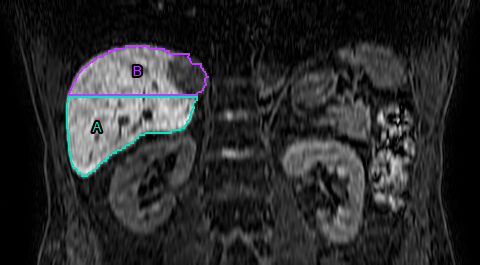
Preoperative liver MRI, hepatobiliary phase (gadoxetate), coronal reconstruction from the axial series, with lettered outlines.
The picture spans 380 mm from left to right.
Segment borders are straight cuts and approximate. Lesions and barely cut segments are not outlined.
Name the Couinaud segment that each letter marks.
A: Couinaud segment VI
B: Couinaud segment VII